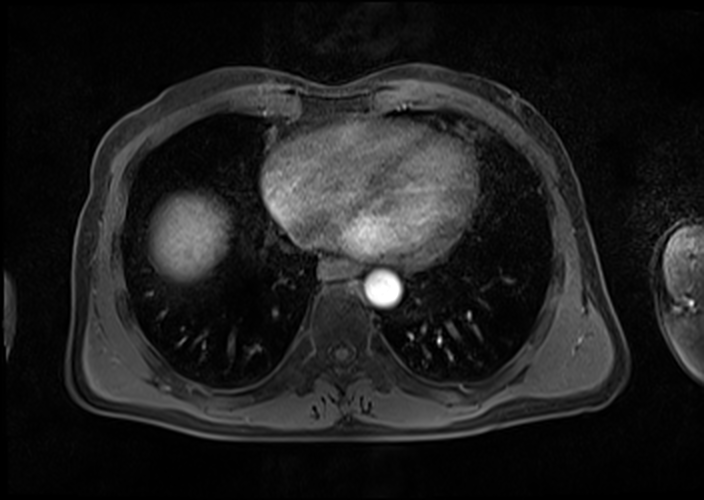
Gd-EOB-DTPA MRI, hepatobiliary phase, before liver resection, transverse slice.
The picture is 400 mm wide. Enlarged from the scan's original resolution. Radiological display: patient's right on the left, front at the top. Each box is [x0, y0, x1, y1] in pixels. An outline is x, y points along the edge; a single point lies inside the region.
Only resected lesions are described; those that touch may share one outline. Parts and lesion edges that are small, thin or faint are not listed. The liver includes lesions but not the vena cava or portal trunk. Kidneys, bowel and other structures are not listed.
The liver occupies outline 190,194 201,194 213,200 225,216 225,235 219,248 221,251 210,257 199,273 174,277 160,267 150,232 158,210 166,202.
No lesion that was later resected is cut by this slice.